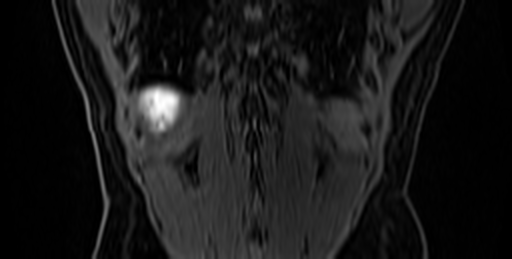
Gadoxetic acid (Gd-EOB-DTPA) enhanced liver MRI, hepatobiliary phase, coronal reformatted image.
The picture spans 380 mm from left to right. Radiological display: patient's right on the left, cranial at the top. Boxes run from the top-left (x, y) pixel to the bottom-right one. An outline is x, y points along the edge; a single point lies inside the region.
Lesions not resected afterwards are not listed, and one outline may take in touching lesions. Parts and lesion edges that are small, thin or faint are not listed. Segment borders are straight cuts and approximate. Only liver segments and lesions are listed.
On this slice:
- Couinaud segment VII: (146, 90) to (177, 119)
No lesion that was later resected is cut by this slice.